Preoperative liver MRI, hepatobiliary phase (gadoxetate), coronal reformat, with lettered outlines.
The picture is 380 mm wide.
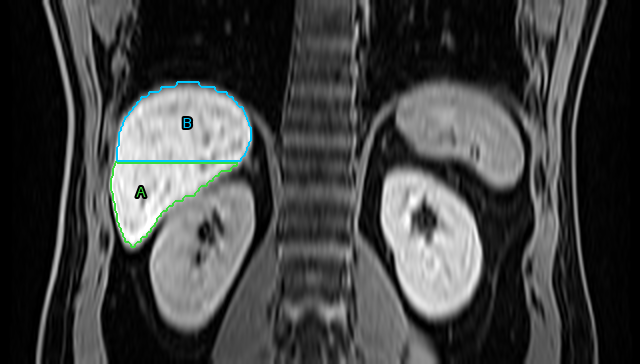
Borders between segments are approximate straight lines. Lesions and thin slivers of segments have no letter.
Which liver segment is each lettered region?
A: segment VI
B: segment VII